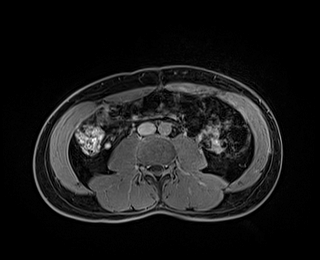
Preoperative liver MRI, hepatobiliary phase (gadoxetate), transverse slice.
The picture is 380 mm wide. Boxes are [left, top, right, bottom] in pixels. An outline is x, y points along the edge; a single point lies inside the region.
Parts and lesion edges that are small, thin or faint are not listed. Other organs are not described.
The right back muscle group (paraspinal) is seen at [97, 182, 157, 211]. The left back muscle group (paraspinal) occupies [165, 179, 221, 208].